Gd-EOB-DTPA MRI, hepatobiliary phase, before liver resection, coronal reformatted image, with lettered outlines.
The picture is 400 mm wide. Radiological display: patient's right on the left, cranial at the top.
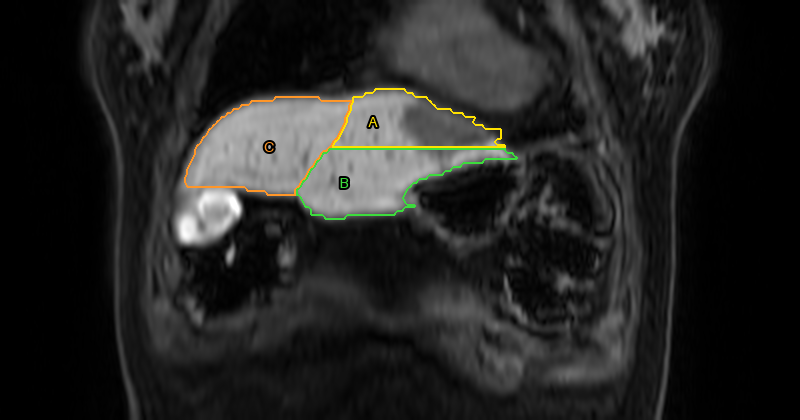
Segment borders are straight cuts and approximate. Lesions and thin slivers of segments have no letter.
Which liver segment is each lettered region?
A: segment II
B: segment III
C: segment IV